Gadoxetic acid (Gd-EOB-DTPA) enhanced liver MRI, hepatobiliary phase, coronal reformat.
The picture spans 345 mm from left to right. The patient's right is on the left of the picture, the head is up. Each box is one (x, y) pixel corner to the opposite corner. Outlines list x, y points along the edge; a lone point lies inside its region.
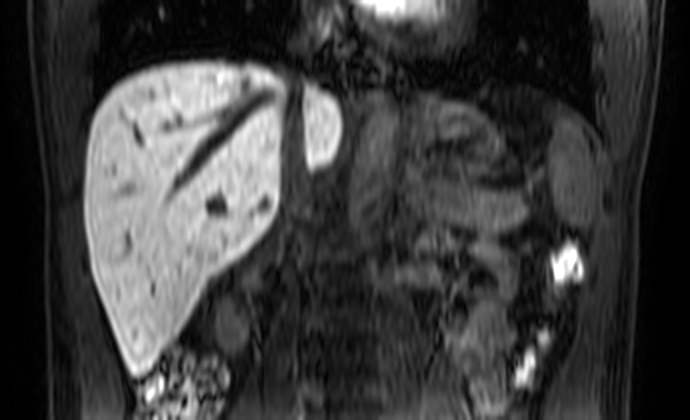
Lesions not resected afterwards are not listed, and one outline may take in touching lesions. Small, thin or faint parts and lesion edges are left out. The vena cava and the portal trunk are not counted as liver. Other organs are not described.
The liver lies at (84, 60) to (283, 375) and (304, 88) to (341, 167). The spleen lies at (550, 116) to (593, 227).
No lesion that was later resected is cut by this slice.